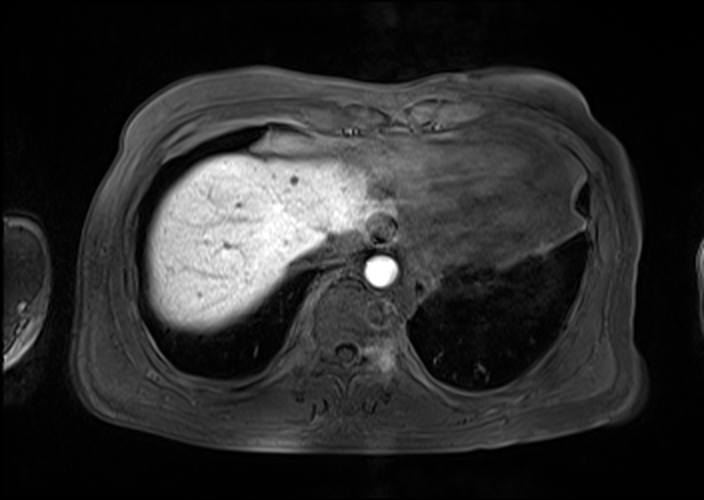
Gd-EOB-DTPA MRI, hepatobiliary phase, before liver resection, axial slice.
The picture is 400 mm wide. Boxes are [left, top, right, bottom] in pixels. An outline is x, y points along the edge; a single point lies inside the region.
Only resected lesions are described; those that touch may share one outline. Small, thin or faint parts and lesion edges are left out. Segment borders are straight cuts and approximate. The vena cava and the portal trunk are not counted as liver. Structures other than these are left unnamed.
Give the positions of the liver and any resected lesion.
Liver: outline 222,156 337,166 363,180 371,209 359,225 328,231 315,245 288,261 279,279 243,311 207,327 174,323 160,313 152,297 150,236 168,194 194,168.
No resected lesion lies on this slice.